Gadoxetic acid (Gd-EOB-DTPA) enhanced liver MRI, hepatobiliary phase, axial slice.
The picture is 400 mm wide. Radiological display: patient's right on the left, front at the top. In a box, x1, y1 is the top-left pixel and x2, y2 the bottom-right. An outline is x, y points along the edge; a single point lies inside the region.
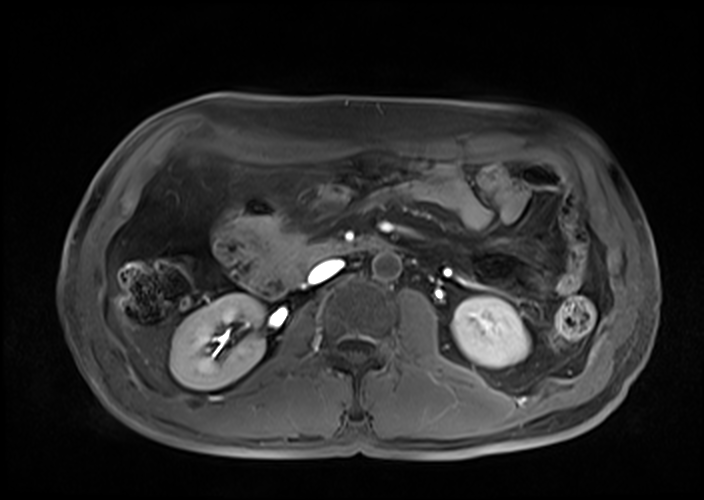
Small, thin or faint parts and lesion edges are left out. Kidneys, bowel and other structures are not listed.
Located structures:
- Right paraspinal muscle group (erector spinae): outline 320,374 339,376 349,388 337,427 327,435 252,435 208,427 196,419 200,408 227,406 255,396 284,378 315,378
- Left paraspinal muscle group (erector spinae): outline 394,362 409,362 430,378 501,394 511,400 513,411 491,425 453,435 378,435 374,433 372,418 364,407 364,388 370,376 387,374